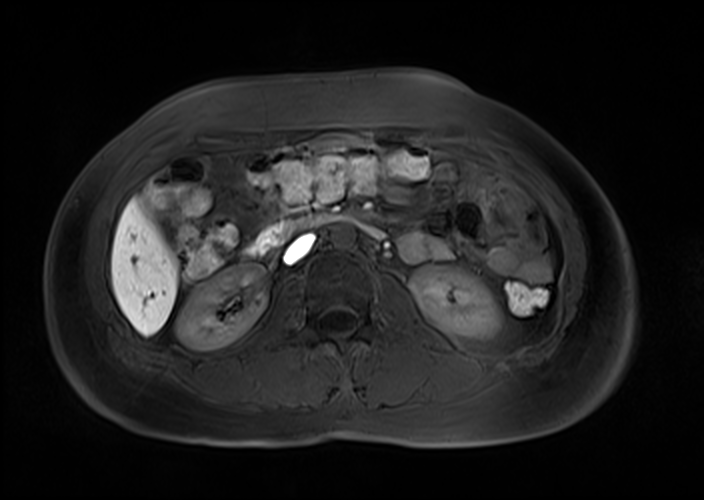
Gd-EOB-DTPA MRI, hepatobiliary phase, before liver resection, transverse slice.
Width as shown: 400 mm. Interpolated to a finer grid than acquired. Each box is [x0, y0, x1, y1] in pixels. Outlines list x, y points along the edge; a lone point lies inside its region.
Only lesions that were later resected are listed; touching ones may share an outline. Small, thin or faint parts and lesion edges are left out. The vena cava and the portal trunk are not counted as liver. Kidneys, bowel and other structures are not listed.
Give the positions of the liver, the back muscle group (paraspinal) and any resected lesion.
The liver is seen at outline 130,198 135,200 141,215 159,236 175,272 171,309 163,325 153,333 142,333 124,313 116,299 112,277 114,232. The right back muscle group (paraspinal) occupies outline 290,348 312,358 325,356 337,362 339,375 335,387 329,388 323,403 276,405 222,401 194,379 194,372 212,360 255,356 262,352 277,354. The left back muscle group (paraspinal) lies at (392, 374).